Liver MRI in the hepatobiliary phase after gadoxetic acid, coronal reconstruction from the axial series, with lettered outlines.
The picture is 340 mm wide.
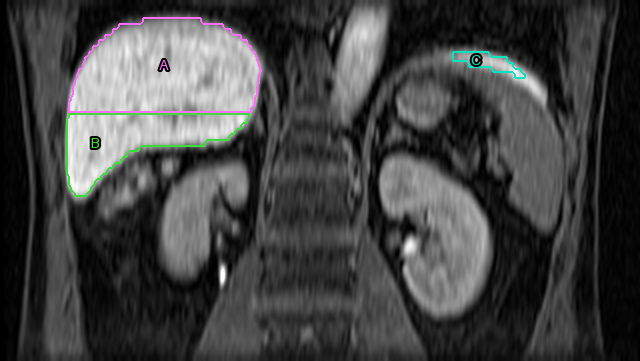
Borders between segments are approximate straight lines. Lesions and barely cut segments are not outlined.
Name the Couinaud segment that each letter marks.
A: segment 7
B: segment 6
C: segment 2